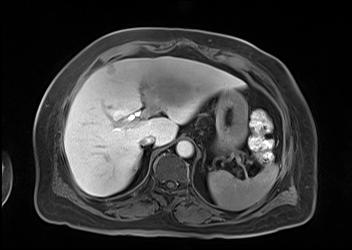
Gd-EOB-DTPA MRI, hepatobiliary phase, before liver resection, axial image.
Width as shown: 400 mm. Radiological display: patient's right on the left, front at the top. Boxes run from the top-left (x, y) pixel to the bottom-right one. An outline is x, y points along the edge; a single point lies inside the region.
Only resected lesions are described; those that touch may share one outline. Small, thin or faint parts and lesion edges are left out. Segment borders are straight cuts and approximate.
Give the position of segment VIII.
Outline 93,73 133,111 128,116 129,119 136,122 142,122 146,131 146,136 142,137 138,142 64,142 64,130 70,105 83,83.
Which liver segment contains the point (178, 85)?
Segment II.
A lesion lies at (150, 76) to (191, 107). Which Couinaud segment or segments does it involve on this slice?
Segment II.
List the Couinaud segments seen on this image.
Segments I, II, IV, VII and VIII.